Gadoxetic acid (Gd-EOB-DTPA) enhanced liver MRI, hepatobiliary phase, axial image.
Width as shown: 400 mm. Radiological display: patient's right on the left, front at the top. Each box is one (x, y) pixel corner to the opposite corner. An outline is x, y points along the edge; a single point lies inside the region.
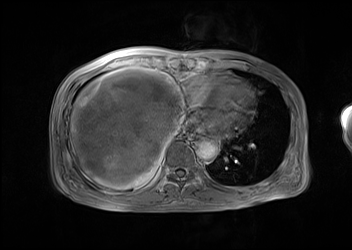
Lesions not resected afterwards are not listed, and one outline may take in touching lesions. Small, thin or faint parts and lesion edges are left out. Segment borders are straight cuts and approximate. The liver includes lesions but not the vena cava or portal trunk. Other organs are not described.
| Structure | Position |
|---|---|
| liver | (71, 67) to (184, 189) |
| focal liver lesion | (75, 68) to (180, 183); in segment VIII, partly also segments VII and IV; 139 mm across on this slice; hypointense relative to the liver |